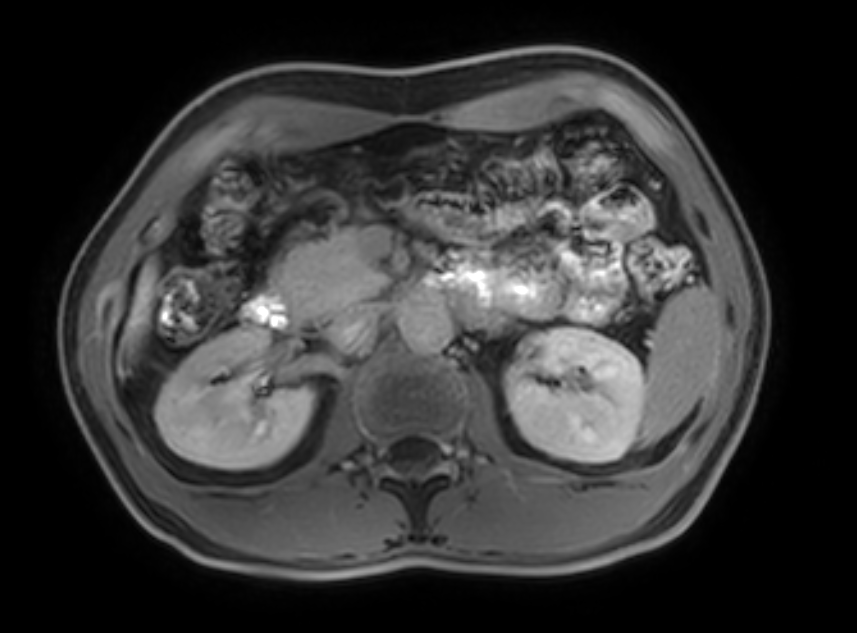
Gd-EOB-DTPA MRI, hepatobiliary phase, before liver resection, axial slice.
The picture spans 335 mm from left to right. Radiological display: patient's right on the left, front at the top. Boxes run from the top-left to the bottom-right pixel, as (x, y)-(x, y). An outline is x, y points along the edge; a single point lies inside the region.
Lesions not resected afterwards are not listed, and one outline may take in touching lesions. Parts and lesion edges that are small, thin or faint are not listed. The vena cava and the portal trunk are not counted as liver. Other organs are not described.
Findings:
- Liver: outline (150, 257) (156, 259) (157, 270) (149, 327) (144, 339) (139, 342) (140, 349) (128, 373) (122, 375) (118, 371) (117, 361) (118, 344) (123, 339) (119, 333) (131, 317) (137, 283) (146, 261)
- Spleen: (648, 288)-(716, 434)
- Right paraspinal musculature: (198, 470)-(406, 552)
- Left paraspinal musculature: (428, 460)-(643, 550)
No lesion that was later resected is cut by this slice.